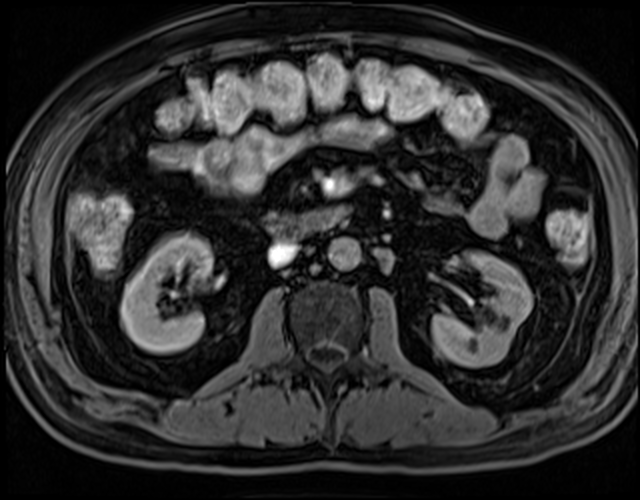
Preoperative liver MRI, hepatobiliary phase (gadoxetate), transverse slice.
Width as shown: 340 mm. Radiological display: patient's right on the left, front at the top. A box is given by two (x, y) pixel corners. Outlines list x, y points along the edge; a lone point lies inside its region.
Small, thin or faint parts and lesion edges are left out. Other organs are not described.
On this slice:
- Right back muscle group (paraspinal): (166, 386)-(323, 445)
- Left back muscle group (paraspinal): (338, 382)-(495, 445)